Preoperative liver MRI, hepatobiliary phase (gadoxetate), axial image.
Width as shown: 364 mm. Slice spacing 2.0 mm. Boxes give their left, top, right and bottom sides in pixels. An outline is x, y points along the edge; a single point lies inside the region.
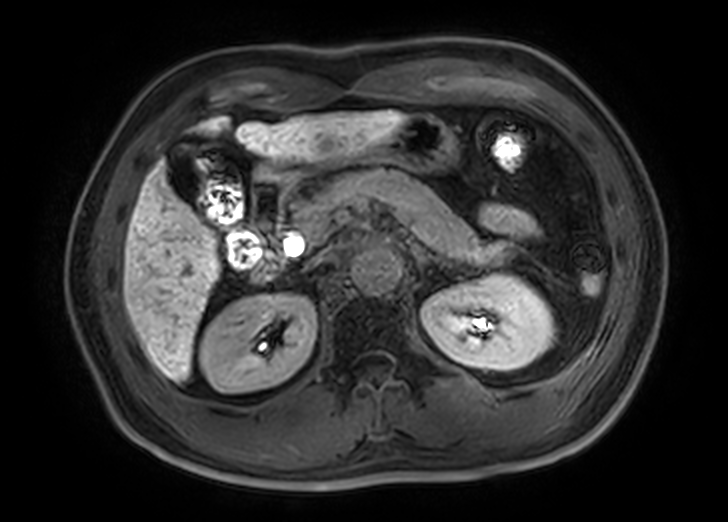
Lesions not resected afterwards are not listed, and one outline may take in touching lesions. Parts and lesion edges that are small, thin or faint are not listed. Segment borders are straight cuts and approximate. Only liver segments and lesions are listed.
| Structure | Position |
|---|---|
| segment 3 | outline (380, 110) (399, 114) (401, 121) (385, 137) (350, 153) (339, 167) (320, 167) (315, 159) (266, 155) (250, 149) (238, 137) (244, 124) (273, 126) (300, 116) |
| segment 5 | outline (156, 166) (161, 166) (175, 197) (211, 232) (215, 271) (124, 279) (130, 220) (140, 190) |
| segment 6 | outline (194, 272) (215, 272) (215, 279) (207, 290) (193, 334) (187, 375) (174, 379) (154, 363) (136, 331) (124, 299) (124, 280) |
| hepatic lesion | outline (314, 134) (343, 134) (349, 140) (349, 157) (339, 167) (320, 167) (308, 147); lying in segment 3; 22 mm across on this slice; darker than the surrounding parenchyma |